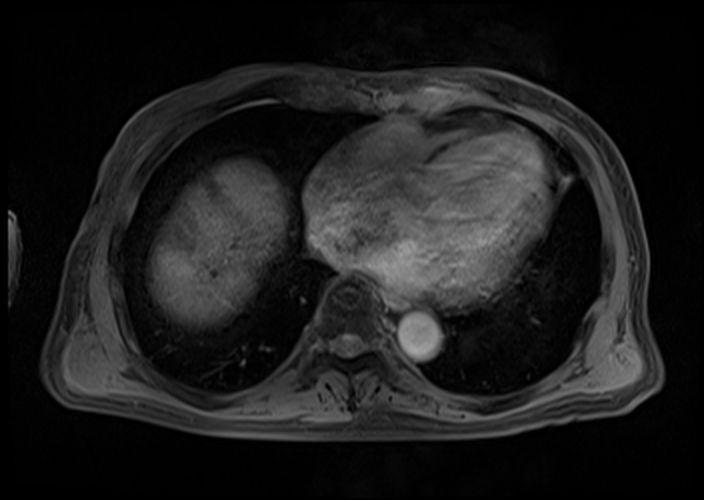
Gadoxetic acid (Gd-EOB-DTPA) enhanced liver MRI, hepatobiliary phase, transverse slice.
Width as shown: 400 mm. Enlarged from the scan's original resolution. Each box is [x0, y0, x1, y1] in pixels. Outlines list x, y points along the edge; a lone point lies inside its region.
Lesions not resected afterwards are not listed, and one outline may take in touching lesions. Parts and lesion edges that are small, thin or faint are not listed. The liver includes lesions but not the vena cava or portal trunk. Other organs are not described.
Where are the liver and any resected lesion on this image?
The liver lies at outline 224,164 251,164 277,180 281,188 281,231 277,241 265,248 269,255 263,260 257,279 247,293 217,321 196,327 178,317 160,297 154,283 154,250 160,245 158,234 172,208 200,180 205,180 212,170.
This slice passes through no resected lesion.